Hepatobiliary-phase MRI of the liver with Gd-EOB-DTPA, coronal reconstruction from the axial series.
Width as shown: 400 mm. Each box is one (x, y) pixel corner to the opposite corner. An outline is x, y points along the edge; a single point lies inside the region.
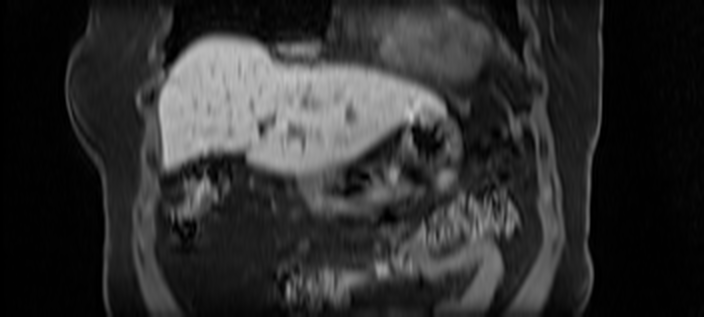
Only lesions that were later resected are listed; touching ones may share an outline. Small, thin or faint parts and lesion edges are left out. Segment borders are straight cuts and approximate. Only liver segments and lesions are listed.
Findings:
- Segment II (left lateral section, superior): outline 323,63 356,63 359,69 398,74 401,79 410,79 413,85 421,85 423,90 436,95 443,109 290,110 308,69 320,69
- Segment III (left lateral section, inferior): outline 287,111 419,111 419,114 413,115 410,121 400,121 357,157 347,157 344,163 331,163 328,168 315,168 312,173 285,173 282,168 263,168 260,163 251,163 248,154
- Segment IV (left medial section): outline 205,37 244,37 265,48 272,63 300,63 307,72 289,110 275,125 261,122 259,130 269,130 250,152 215,147 182,163 167,163 160,96 174,64
No lesion that was later resected is cut by this slice.